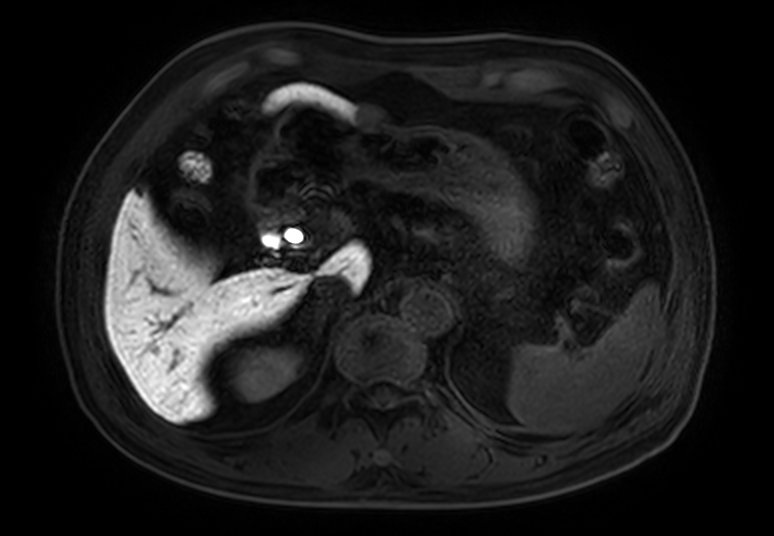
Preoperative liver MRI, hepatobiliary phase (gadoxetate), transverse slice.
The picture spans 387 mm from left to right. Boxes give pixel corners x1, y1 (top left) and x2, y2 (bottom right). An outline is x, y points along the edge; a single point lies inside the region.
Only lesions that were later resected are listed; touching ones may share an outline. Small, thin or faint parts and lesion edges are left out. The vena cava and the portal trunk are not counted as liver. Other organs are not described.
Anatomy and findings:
- Liver: outline 136,188 149,196 169,237 186,254 213,268 218,280 262,268 279,268 289,270 292,276 301,276 305,282 301,293 286,301 277,313 232,333 205,356 199,381 207,411 185,423 164,419 142,401 112,351 108,333 106,304 112,244 122,208 and outline 282,84 307,84 321,88 353,104 355,111 349,117 342,117 327,107 298,99 297,101 282,101 269,110 267,117 262,115 260,102 264,94 275,90 and outline 352,244 361,246 361,249 369,256 369,277 361,289 352,289 349,283 342,281 339,277 326,275 322,271 334,256 341,254 344,248
- Spleen: outline 646,284 661,292 661,309 649,353 629,393 611,411 577,429 546,431 522,423 508,407 508,376 516,354 528,346 564,352 595,346